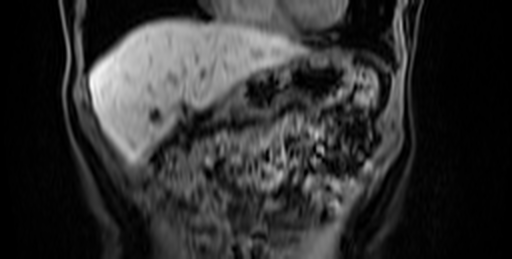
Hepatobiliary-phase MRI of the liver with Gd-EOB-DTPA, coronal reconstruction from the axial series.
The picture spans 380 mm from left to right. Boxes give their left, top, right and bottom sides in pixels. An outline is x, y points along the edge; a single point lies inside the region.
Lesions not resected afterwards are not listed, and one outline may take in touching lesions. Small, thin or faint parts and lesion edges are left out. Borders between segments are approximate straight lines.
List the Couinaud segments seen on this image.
Segments II, III, IV, V and VIII.
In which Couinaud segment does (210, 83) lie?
Segment III.
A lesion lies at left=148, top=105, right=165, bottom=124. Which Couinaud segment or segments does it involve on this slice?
Segment IV.
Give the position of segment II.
Outline (217, 24) (252, 24) (254, 28) (280, 32) (282, 36) (294, 40) (297, 45) (303, 45) (307, 49) (307, 55) (292, 56) (284, 64) (274, 64) (272, 68) (206, 68).
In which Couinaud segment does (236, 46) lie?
Segment II.
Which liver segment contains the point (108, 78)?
Segment VIII.
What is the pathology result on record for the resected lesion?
Hepatic angiomyolipoma.